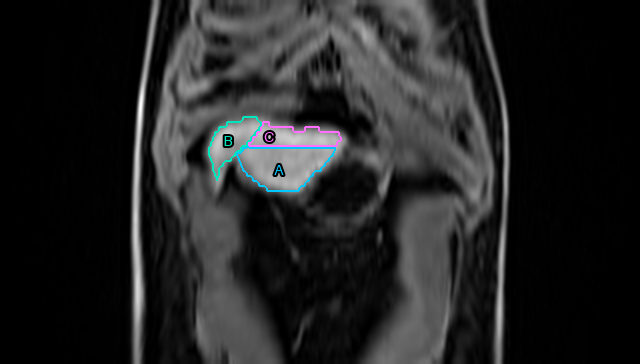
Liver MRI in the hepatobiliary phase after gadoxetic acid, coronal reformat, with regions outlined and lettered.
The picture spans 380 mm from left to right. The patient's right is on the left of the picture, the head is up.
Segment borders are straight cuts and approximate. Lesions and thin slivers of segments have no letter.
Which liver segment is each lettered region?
A: segment 3
B: segment 4
C: segment 2